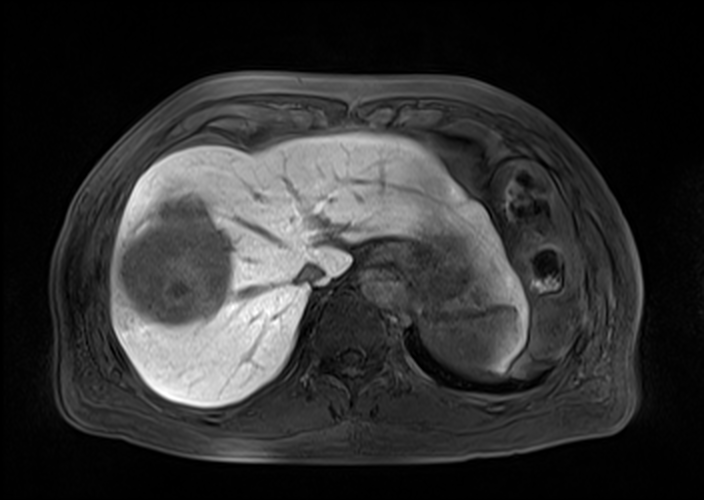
Gd-EOB-DTPA MRI, hepatobiliary phase, before liver resection, axial slice.
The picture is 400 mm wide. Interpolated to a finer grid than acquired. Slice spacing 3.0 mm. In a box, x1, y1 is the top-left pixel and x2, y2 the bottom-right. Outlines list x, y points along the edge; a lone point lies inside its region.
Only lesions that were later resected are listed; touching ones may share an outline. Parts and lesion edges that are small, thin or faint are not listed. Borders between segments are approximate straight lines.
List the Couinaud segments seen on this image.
Segments I, III, IV, VII and VIII.
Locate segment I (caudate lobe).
Outline 316,244 333,244 351,256 349,267 325,285 314,285 314,280 326,274 315,263 306,261 306,252.
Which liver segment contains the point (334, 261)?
Segment I (caudate lobe).
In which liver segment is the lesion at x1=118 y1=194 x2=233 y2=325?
Segment VIII.
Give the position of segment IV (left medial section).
Outline 342,134 365,135 335,233 328,231 324,220 320,219 321,239 305,255 152,169 160,160 196,146 225,146 244,154 255,154 298,138.
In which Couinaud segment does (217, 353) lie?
Segment VII (right posterior section, superior).